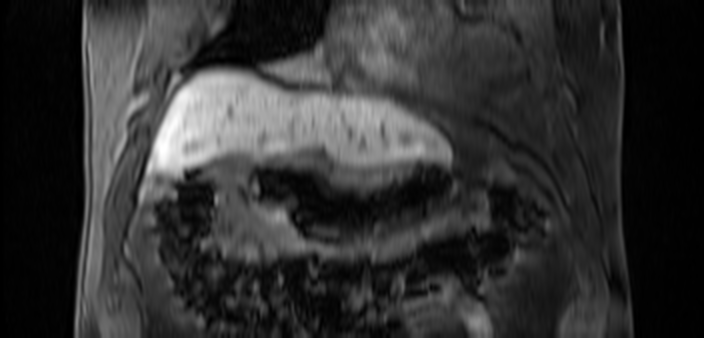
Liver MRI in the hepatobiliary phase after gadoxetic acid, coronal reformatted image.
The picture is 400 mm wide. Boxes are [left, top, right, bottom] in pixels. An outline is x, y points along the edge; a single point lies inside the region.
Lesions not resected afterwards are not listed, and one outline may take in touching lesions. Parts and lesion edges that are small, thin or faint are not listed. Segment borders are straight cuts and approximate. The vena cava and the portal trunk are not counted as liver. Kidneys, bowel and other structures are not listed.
The liver occupies [150, 74, 455, 173].